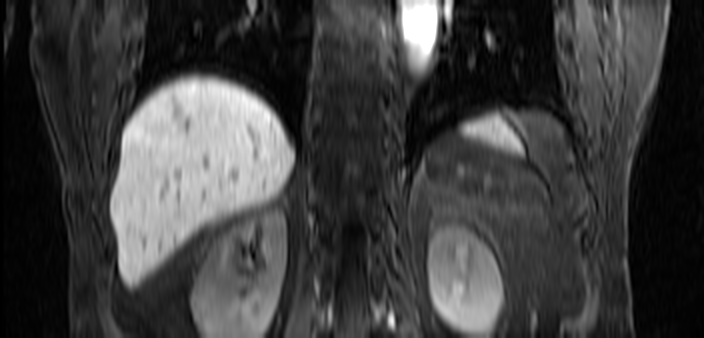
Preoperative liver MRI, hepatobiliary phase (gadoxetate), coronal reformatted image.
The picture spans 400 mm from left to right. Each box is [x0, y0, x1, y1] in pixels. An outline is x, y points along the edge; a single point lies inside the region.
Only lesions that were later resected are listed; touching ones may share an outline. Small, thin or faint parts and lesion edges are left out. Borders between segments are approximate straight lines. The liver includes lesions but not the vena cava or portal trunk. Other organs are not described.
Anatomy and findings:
- Liver: [112, 79, 293, 289] and [456, 116, 521, 147]
- Spleen: [426, 143, 545, 200]
This slice passes through no resected lesion.